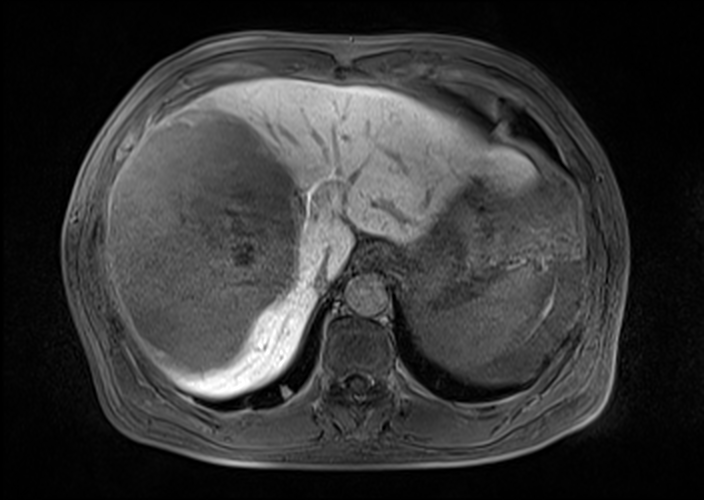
Preoperative liver MRI, hepatobiliary phase (gadoxetate), axial image.
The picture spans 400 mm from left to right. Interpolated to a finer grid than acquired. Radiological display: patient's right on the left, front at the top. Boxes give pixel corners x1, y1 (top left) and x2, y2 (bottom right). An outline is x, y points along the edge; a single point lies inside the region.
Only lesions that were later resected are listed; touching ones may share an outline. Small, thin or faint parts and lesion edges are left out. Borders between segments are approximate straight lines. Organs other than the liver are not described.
Anatomy and findings:
- Segment 1: outline 326,216 341,218 349,226 353,234 353,245 349,250 347,259 339,268 339,271 331,277 326,269 326,254 322,251 322,246 312,237 312,228
- Segment 2: x1=336 y1=88 x2=533 y2=241
- Segment 4: outline 276,78 351,88 351,131 335,186 335,215 318,219 240,85
- Segment 7: outline 316,272 311,286 315,303 305,320 297,347 287,363 263,383 229,395 210,395 178,383 158,365
- Segment 8: outline 232,86 241,86 313,208 319,221 311,228 311,237 321,246 323,261 315,273 156,363 144,349 118,295 108,229 112,184 134,148 156,122 214,90
- Liver lesion: x1=112 y1=106 x2=305 y2=375; lying in segment 8; longest diameter 154 mm here; darker than the surrounding parenchyma